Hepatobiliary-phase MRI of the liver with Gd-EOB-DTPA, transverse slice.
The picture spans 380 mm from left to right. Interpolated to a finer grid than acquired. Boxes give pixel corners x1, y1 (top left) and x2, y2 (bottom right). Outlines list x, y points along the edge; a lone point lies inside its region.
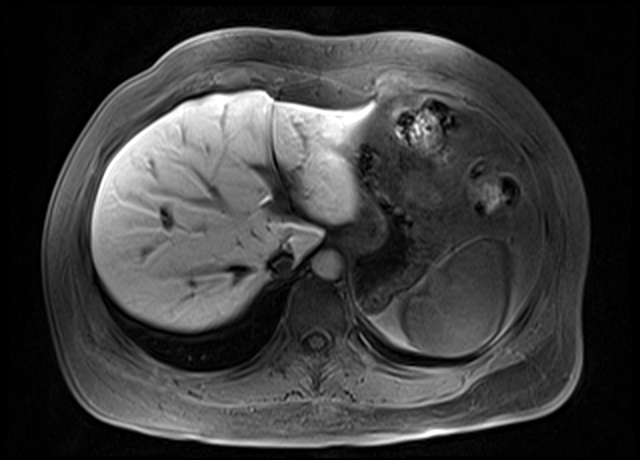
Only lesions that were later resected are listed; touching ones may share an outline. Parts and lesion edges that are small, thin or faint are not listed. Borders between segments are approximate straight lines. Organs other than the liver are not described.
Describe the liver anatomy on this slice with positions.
Segment I: outline 282,220 313,224 321,228 323,235 315,247 312,247 305,255 296,257 287,245 278,243 274,237 274,226 276,222 281,222. Segment III occupies outline 276,102 320,110 367,108 367,113 341,148 355,190 355,207 347,219 334,223 308,211 298,170 288,167 278,153. Segment IV occupies outline 252,90 265,92 275,102 279,157 272,147 269,159 257,166 267,186 263,209 277,220 273,235 226,205 195,173 144,133 186,102. Segment VII is seen at outline 252,266 263,266 265,272 265,279 255,293 229,317 197,329 168,327 134,315 110,293 102,279 124,272 150,270 185,272 229,268 241,274. Segment VIII: outline 140,132 159,144 172,160 195,174 226,206 275,238 277,247 263,265 185,271 150,269 124,271 105,277 98,273 92,255 92,212 98,188 110,162.